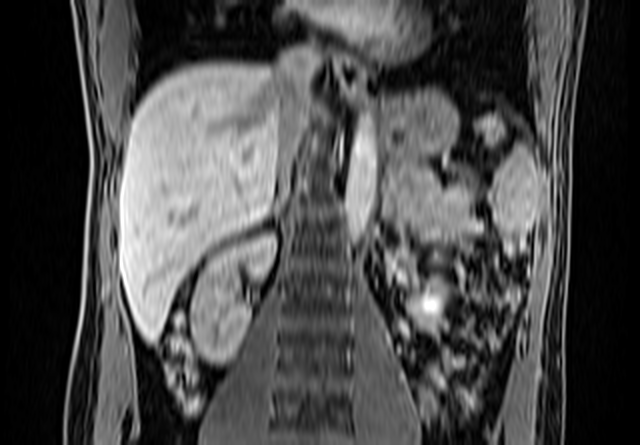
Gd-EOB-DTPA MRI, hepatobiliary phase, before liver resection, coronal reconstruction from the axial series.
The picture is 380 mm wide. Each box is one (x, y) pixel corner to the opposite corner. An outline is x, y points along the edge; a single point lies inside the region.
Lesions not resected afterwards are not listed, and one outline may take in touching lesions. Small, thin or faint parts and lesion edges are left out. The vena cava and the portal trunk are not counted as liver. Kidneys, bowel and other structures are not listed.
The liver occupies (118, 61) to (279, 343). The spleen occupies (494, 147) to (537, 232).
No lesion that was later resected is cut by this slice.